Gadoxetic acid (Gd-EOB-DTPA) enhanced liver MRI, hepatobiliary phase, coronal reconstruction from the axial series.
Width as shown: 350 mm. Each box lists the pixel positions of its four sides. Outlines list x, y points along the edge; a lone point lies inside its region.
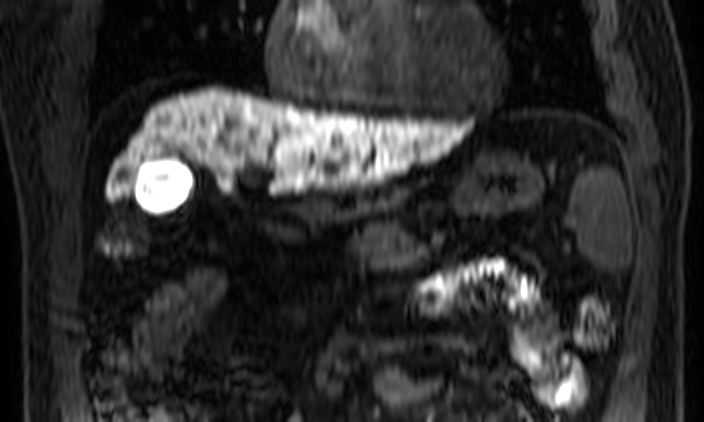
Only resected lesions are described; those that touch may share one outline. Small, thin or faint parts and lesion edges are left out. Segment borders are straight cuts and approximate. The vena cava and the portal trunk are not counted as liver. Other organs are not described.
Liver: outline (209, 84) (317, 113) (475, 119) (448, 152) (426, 164) (408, 164) (378, 184) (275, 192) (282, 173) (273, 164) (246, 164) (231, 173) (234, 188) (219, 188) (216, 173) (193, 160) (142, 160) (128, 192) (103, 192) (112, 165) (150, 117) (173, 96). The spleen occupies outline (598, 165) (611, 169) (619, 178) (625, 211) (629, 214) (629, 260) (617, 268) (608, 268) (586, 256) (572, 219) (574, 182) (586, 169) (596, 169).
No lesion that was later resected is cut by this slice.